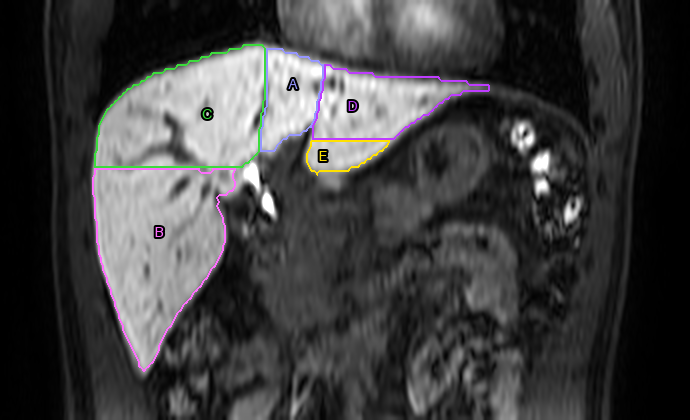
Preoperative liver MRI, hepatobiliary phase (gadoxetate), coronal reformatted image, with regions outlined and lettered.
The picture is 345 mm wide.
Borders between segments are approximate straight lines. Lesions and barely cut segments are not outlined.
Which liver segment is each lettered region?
A: segment 4
B: segment 5
C: segment 8
D: segment 2
E: segment 3